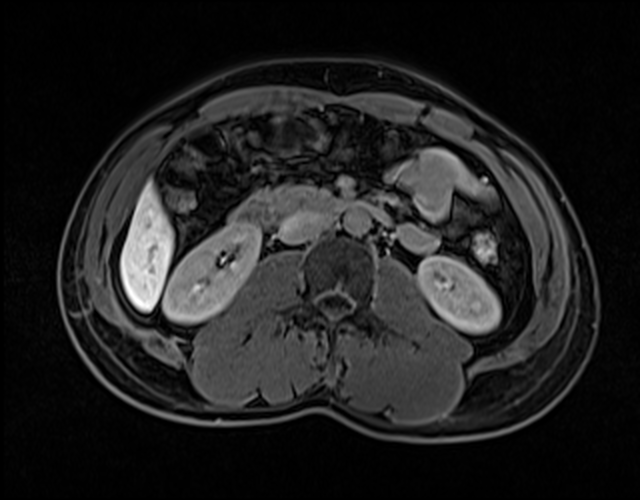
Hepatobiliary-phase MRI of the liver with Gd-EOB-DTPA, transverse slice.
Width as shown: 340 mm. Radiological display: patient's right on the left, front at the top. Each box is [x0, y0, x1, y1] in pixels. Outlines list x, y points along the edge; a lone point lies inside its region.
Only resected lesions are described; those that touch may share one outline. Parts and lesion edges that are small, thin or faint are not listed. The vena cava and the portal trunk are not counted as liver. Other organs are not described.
Liver: [120, 186, 171, 309]. The right back muscle group (paraspinal) occupies [192, 332, 323, 403]. The left back muscle group (paraspinal) lies at [340, 336, 461, 421].
This slice passes through no resected lesion.